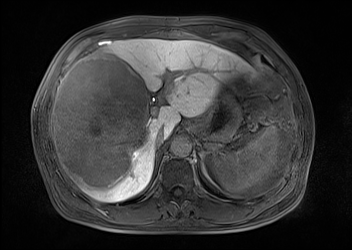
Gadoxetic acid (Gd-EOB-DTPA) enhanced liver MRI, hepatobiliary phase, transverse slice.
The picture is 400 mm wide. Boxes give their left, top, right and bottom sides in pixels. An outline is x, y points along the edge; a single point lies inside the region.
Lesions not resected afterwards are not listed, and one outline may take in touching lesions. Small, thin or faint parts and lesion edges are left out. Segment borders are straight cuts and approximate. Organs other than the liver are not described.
Segment I (caudate lobe) lies at (168, 115). Segment III (left lateral section, inferior) lies at (202, 66). Segment IV (left medial section): (150, 57). Segment V (right anterior section, inferior): (101, 110). Segment VI (right posterior section, inferior) is seen at (129, 175). The lesion lies at left=54, top=52, right=149, bottom=188, in segment V, 156 mm across on this slice, darker than the surrounding parenchyma.